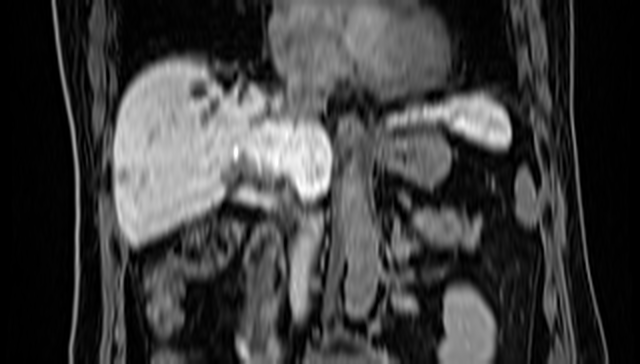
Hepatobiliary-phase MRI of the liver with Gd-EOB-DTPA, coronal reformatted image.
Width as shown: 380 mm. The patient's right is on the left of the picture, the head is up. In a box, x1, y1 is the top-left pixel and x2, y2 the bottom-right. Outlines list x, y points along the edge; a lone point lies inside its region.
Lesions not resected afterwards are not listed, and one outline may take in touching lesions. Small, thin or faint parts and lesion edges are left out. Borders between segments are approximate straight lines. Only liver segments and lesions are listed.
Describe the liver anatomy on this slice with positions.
Segment 1 lies at outline 303,121 318,121 329,137 331,175 322,196 303,196 288,173 281,171 278,165. Segment 2 occupies outline 471,91 484,91 503,107 511,137 508,146 477,141 464,130 454,130 446,120 390,125 395,111 404,111 407,106 438,106 441,101 468,96. Segment 5 occupies outline 114,172 232,172 233,175 227,195 214,206 201,211 199,216 191,216 189,221 179,221 168,232 162,232 160,237 152,237 150,242 139,242 135,247 124,236 118,221 and point (246, 194). Segment 8 lies at outline 170,56 200,61 223,91 246,96 254,86 263,92 267,116 285,112 295,135 276,166 229,161 225,171 114,171 116,122 128,87 141,71. Focal liver lesion: x1=118 y1=167 x2=133 y2=186 and x1=138 y1=172 x2=149 y2=191, in segment 5, measuring 13 mm on this slice (largest piece), hypointense to the surrounding liver.